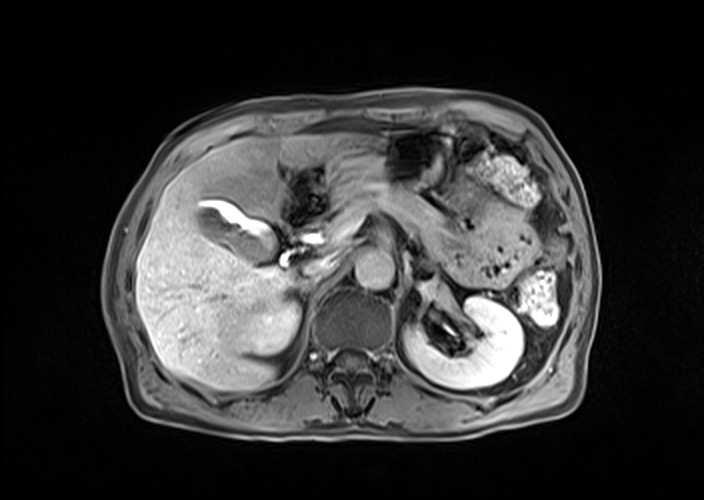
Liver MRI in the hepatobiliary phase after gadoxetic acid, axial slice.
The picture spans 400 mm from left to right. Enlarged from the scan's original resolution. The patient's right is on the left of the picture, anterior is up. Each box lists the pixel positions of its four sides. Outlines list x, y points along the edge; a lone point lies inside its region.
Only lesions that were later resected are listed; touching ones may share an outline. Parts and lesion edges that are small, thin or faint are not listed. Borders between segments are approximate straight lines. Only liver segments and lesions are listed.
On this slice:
- Segment III (left lateral section, inferior): outline (330, 134) (353, 136) (359, 143) (347, 153) (334, 153) (303, 167) (288, 165) (285, 161) (282, 161) (280, 146) (286, 138) (290, 136) (329, 136)
- Segment IV (left medial section): outline (240, 140) (265, 140) (279, 150) (281, 159) (275, 165) (285, 182) (285, 195) (277, 221) (246, 215) (239, 203) (225, 195) (196, 197) (174, 183) (192, 162)
- Segment V (right anterior section, inferior): outline (172, 182) (195, 196) (195, 221) (204, 238) (254, 268) (279, 270) (283, 274) (281, 289) (144, 321) (136, 295) (138, 256) (162, 196)
- Segment VI (right posterior section, inferior): outline (274, 290) (277, 291) (238, 311) (223, 332) (225, 345) (234, 356) (271, 370) (271, 377) (253, 389) (218, 389) (172, 371) (158, 357) (144, 323)